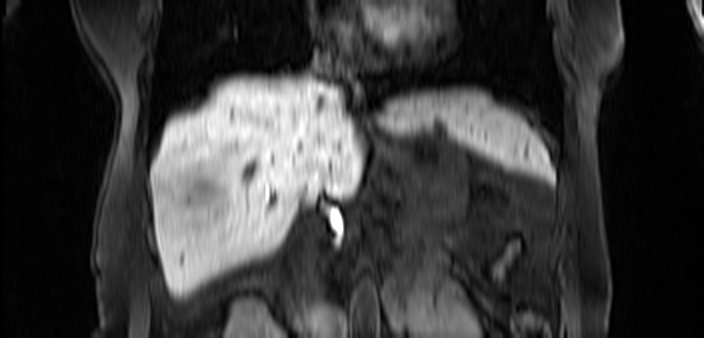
Preoperative liver MRI, hepatobiliary phase (gadoxetate), coronal reconstruction from the axial series.
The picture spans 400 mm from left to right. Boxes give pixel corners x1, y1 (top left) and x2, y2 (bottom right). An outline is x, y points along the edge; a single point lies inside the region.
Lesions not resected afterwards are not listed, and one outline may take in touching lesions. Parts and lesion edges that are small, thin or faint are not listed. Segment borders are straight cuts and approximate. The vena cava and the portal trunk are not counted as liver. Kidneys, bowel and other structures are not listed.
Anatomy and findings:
- Liver: outline 223,79 270,79 273,85 318,79 333,85 343,107 341,120 363,143 359,188 348,200 335,200 324,189 316,200 302,195 285,236 268,258 221,268 214,279 195,284 177,300 166,289 154,241 150,165 170,117 198,111 and outline 435,90 480,90 495,106 508,106 517,116 522,116 529,130 541,138 555,165 555,183 527,179 524,173 511,173 508,168 501,168 498,163 491,163 488,157 482,157 472,147 461,147 442,131 385,131 384,122 376,120 395,100 412,100 415,95 432,95
- Spleen: outline 513,174 526,174 529,180 549,180 555,191 553,199 557,202 553,223 555,230 550,237 537,237 538,228 530,225 528,207 506,194 506,191 512,188 510,180
- Focal liver lesion: outline 198,180 209,180 207,194 188,194 192,186 198,183; lying in segment VI; longest diameter 14 mm here; hypointense relative to the liver